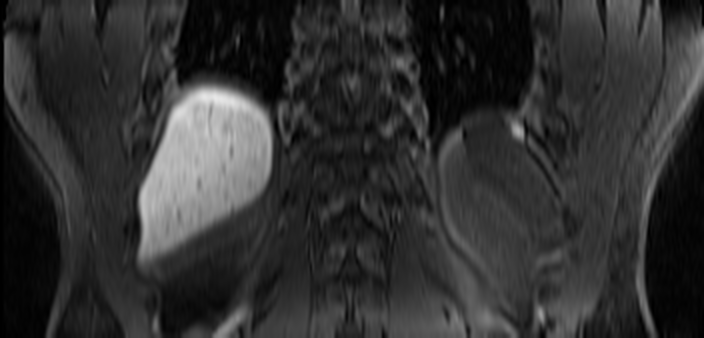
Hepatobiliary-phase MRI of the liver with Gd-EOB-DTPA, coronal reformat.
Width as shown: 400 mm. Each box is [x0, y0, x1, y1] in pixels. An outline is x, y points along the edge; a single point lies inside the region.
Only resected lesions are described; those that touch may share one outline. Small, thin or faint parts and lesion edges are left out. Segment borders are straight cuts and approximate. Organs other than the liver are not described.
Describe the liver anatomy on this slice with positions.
Segment 6 is seen at [140, 153, 271, 258]. Segment 7 is seen at [158, 90, 273, 153].
This slice passes through no resected lesion.